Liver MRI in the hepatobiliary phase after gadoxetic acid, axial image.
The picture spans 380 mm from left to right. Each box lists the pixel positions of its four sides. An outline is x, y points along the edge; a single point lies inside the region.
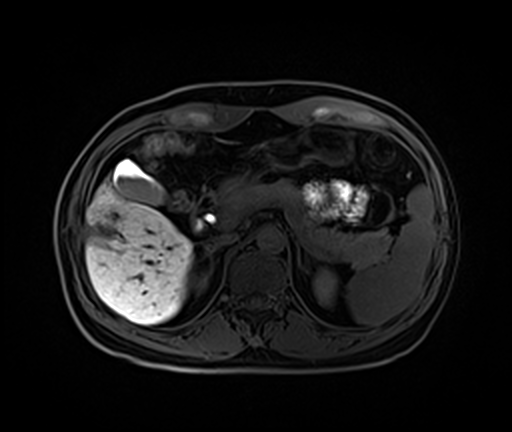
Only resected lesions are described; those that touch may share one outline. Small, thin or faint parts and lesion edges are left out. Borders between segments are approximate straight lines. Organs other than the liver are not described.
S5 lies at outline (102, 184) (109, 184) (118, 196) (136, 204) (143, 204) (167, 218) (171, 225) (187, 238) (191, 253) (88, 265) (86, 212). S6 occupies outline (174, 256) (189, 256) (183, 297) (175, 313) (155, 323) (132, 321) (110, 307) (94, 289) (88, 271) (88, 266) (92, 264). The focal liver lesion is seen at outline (92, 222) (105, 222) (106, 224) (115, 226) (120, 232) (125, 234) (125, 241) (122, 243) (121, 241) (116, 241) (115, 239) (102, 237) (99, 233) (90, 233) (90, 224), lying in S5, measuring 29 mm on this slice, hypointense relative to the liver.